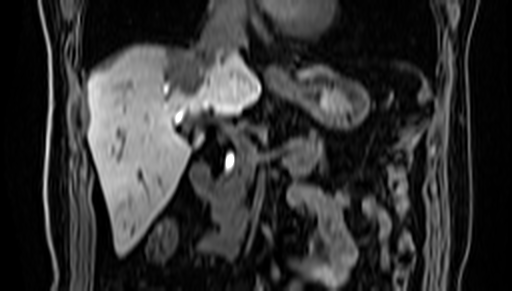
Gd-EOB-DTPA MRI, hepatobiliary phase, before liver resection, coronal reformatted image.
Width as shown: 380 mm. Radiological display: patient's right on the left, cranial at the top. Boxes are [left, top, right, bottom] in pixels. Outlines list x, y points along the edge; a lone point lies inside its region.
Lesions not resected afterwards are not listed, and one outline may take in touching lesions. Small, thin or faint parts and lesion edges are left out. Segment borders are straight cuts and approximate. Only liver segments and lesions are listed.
Segment 1: outline 228,49 237,49 243,63 259,82 257,99 252,104 247,104 240,112 217,112 210,104 212,69 218,57 222,57. Segment 2: (318, 71). Segment 5 occupies outline 90,105 205,105 196,112 183,112 181,116 173,118 171,124 177,136 189,142 191,152 171,196 126,254 116,253 112,223 100,174 88,140. Segment 8: outline 133,44 162,44 165,49 207,49 213,57 213,67 207,86 209,104 89,104 88,82 92,73 100,65 106,65 108,61 118,57 124,49 130,49. Hepatic lesion: [162, 49, 215, 96], lying in segment 8, longest diameter 44 mm here, hypointense to the surrounding liver.